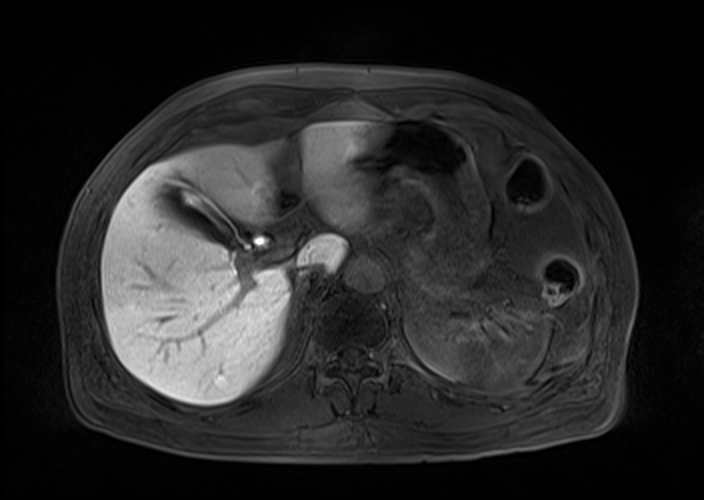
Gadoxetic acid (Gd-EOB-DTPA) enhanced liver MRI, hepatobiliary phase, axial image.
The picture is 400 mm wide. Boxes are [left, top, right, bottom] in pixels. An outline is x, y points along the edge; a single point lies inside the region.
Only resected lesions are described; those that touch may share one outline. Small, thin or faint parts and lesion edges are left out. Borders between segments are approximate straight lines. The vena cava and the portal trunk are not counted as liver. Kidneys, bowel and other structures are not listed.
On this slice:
- Liver: [102, 146, 289, 403] and [296, 232, 347, 273] and [302, 122, 365, 225]
- Spleen: [454, 334, 545, 391]